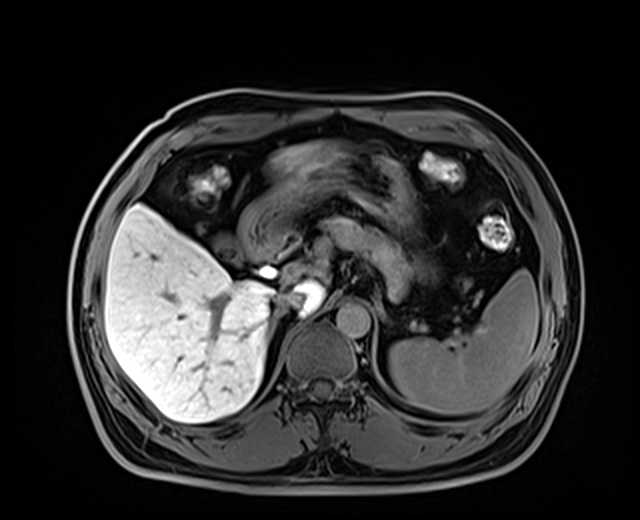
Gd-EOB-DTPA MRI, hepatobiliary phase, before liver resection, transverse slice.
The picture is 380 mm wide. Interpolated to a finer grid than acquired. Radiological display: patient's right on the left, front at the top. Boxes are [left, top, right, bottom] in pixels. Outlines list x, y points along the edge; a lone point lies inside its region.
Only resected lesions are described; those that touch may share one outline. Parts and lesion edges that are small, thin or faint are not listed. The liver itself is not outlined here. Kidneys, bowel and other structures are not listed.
Spleen: outline 520,272 527,274 535,286 537,329 535,341 517,377 491,401 475,409 438,409 412,401 394,381 390,369 390,352 394,346 431,340 448,356 463,352 484,325 488,306.